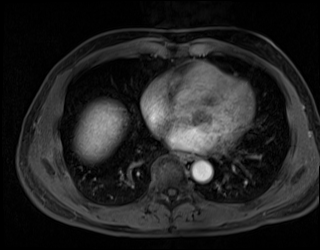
Hepatobiliary-phase MRI of the liver with Gd-EOB-DTPA, axial slice.
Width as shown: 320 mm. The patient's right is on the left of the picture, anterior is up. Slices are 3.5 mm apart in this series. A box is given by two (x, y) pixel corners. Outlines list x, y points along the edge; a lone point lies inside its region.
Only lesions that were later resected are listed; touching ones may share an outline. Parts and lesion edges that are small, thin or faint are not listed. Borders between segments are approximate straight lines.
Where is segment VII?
Outline (81, 143) (112, 143) (112, 144) (99, 154) (91, 155) (83, 149).
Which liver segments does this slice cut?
Segments VII and VIII.
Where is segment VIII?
Outline (102, 104) (112, 105) (119, 111) (121, 116) (121, 123) (114, 141) (81, 142) (81, 133) (89, 115) (96, 107).
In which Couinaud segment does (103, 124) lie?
Segment VIII.